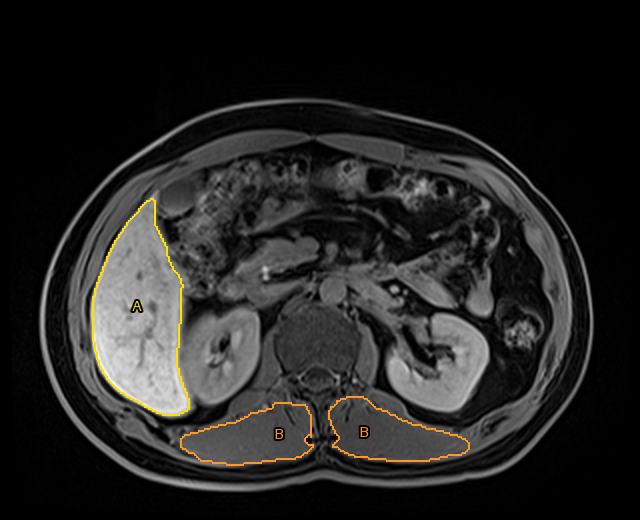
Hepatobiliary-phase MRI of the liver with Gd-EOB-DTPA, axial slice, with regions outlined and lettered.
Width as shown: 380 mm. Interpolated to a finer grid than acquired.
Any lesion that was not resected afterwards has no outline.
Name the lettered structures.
A: liver
B: paraspinal muscle group